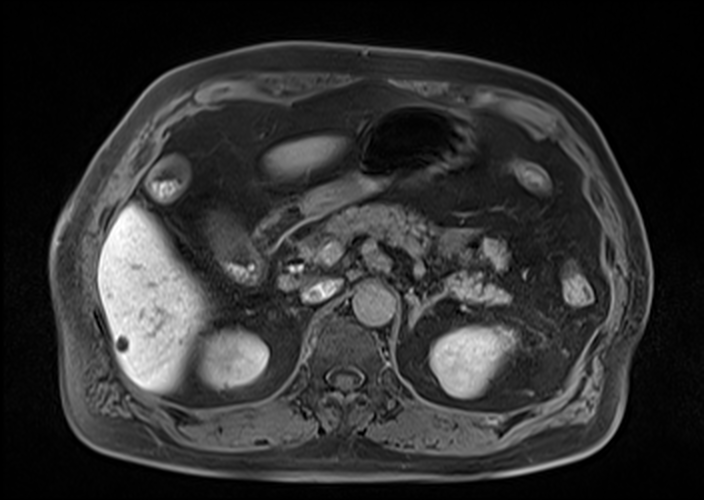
Preoperative liver MRI, hepatobiliary phase (gadoxetate), axial image.
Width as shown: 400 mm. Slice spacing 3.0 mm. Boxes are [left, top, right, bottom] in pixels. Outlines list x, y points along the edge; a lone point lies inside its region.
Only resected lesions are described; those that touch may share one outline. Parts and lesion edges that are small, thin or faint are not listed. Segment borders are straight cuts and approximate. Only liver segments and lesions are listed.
S3 lies at (293, 159). S5: (138, 261). S6 is seen at (152, 339).
No resected lesion lies on this slice.